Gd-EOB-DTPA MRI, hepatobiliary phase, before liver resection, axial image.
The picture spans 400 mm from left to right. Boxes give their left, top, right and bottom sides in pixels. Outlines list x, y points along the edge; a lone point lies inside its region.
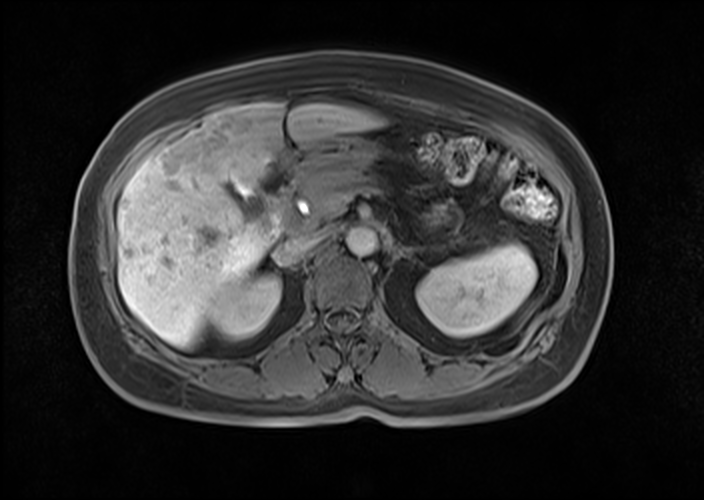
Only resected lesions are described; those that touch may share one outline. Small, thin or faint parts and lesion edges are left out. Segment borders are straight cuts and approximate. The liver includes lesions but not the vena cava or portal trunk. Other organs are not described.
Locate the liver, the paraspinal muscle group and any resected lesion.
The liver lies at left=118, top=100, right=285, bottom=351 and left=288, top=102, right=391, bottom=147. The right paraspinal muscle group lies at left=206, top=342, right=339, bottom=397. The left paraspinal muscle group is seen at left=350, top=344, right=477, bottom=395. Lesion 1 is seen at left=122, top=200, right=131, bottom=207, in S5, longest diameter 6 mm here. Lesion 2 occupies outline (162, 204) (171, 204) (181, 210) (187, 216) (187, 221) (175, 233) (167, 236) (169, 241) (165, 245) (156, 241) (151, 253) (145, 257) (126, 259) (122, 255) (122, 248) (128, 242) (152, 241) (156, 230) (150, 225) (150, 214) and outline (242, 108) (253, 110) (257, 114) (257, 123) (253, 129) (237, 136) (239, 151) (235, 155) (222, 157) (214, 151) (209, 157) (186, 165) (175, 177) (162, 173) (160, 156) (166, 150) (201, 132) (222, 116), lying in S4 and S5, 64 mm across on this slice (largest piece). Lesion 3 occupies left=144, top=174, right=153, bottom=187, in S5, measuring 8 mm on this slice.